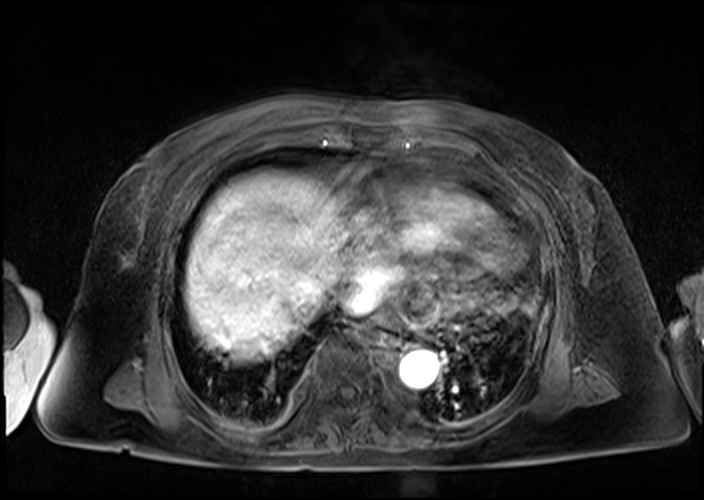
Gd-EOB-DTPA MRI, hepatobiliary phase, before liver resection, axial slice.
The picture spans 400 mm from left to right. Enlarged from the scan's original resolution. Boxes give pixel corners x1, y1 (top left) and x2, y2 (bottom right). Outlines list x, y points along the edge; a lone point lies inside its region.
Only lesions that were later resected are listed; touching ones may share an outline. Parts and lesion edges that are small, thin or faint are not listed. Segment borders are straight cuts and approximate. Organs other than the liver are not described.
Segment II (left lateral section, superior) lies at (334, 235). Segment IV (left medial section) lies at (295, 212). Segment VII (right posterior section, superior): (239, 320). Segment VIII (right anterior section, superior): (233, 252).